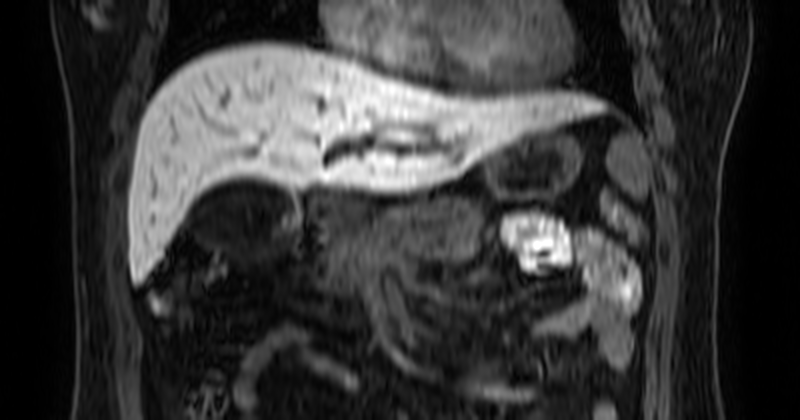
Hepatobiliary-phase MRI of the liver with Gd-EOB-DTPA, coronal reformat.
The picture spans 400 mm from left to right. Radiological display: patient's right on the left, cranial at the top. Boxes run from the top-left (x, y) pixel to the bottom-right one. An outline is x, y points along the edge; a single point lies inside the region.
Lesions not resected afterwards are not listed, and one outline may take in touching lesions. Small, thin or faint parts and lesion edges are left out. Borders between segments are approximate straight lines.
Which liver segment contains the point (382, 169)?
Couinaud segment III.
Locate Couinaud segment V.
Outline 134,168 253,168 255,175 237,175 205,187 191,201 161,258 137,283 132,278 128,258 128,197.
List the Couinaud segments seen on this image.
Couinaud segments II, III, IV, V and VIII.
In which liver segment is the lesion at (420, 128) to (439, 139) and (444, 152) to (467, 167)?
Couinaud segment III.
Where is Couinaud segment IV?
Outline 269,40 348,60 371,73 371,102 357,139 337,139 327,145 321,157 325,166 331,168 327,183 283,187 256,175 264,86 262,44.